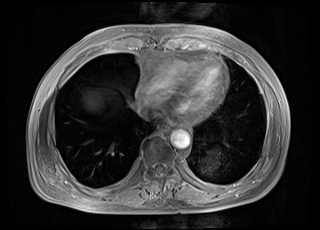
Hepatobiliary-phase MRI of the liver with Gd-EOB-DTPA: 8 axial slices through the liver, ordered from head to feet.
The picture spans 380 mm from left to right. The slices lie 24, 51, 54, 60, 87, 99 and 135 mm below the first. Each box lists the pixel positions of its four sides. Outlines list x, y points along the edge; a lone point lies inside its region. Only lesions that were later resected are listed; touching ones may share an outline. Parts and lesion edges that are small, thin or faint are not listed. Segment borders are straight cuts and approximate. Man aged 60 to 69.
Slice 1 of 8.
Shows segment VIII.
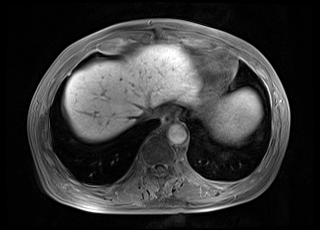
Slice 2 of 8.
Shows segments II, IV, VII and VIII.
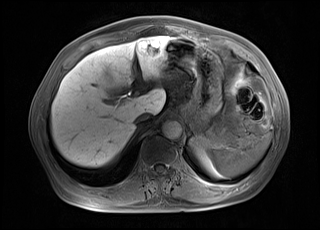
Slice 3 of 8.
Shows segments I, III, IV, VII and VIII. Focal liver lesion at left=138, top=38, right=160, bottom=57, in segment III, 30 mm across on this slice.
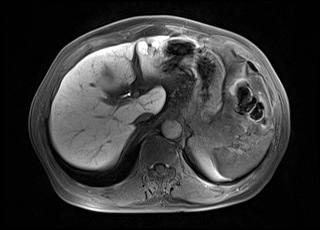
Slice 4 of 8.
Shows segments I, III, IV, V and VI. Focal liver lesion at left=137, top=39, right=160, bottom=55, in segment III, measuring 29 mm on this slice.
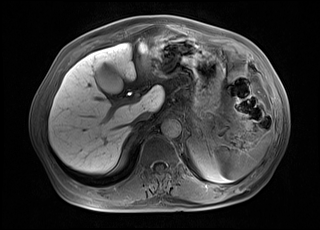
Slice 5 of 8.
Shows segments I, III, IV, V and VI. Focal liver lesion at left=139, top=42, right=148, bottom=53, located in segment III, 15 mm across on this slice.
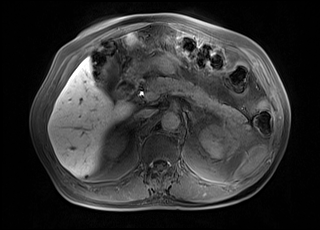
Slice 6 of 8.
Shows segments V and VI.
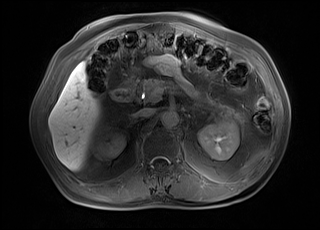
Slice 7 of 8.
Shows segments V and VI.
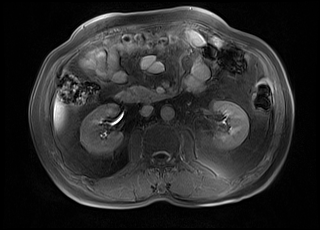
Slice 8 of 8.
Shows the liver.
Overall: focal liver lesion in segment III, up to 31 mm across; later resected. Pathology after resection: hepatocellular carcinoma.